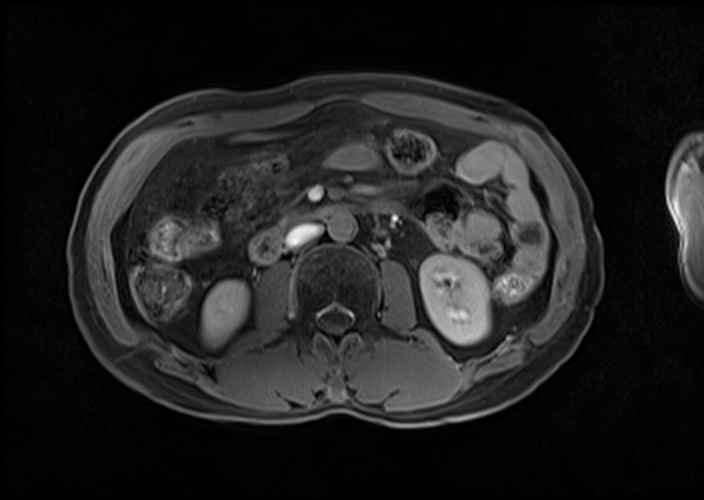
Hepatobiliary-phase MRI of the liver with Gd-EOB-DTPA, transverse slice.
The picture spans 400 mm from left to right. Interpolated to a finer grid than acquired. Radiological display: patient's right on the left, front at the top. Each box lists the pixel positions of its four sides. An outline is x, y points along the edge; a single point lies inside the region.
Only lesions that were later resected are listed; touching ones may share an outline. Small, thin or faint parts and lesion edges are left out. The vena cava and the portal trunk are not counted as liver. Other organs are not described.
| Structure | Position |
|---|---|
| right back muscle group (paraspinal) | left=214, top=346, right=325, bottom=407 |
| left back muscle group (paraspinal) | left=342, top=344, right=459, bottom=409 |
This slice passes through no resected lesion.